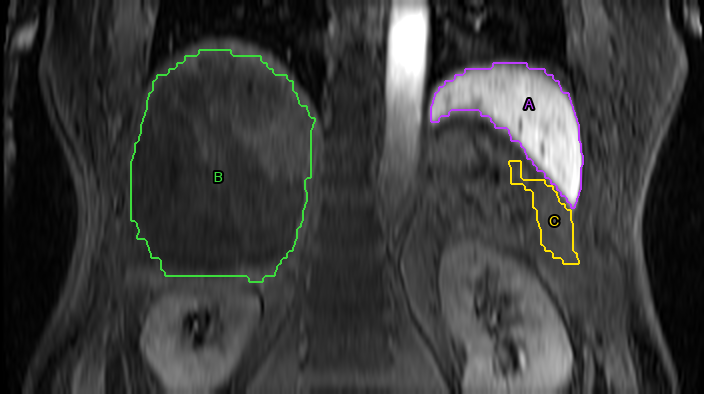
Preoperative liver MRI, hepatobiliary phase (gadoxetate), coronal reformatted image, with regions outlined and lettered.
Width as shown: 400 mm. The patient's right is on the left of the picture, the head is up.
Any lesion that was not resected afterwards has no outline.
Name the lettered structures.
A: liver
B: focal liver lesion (later resected)
C: spleen